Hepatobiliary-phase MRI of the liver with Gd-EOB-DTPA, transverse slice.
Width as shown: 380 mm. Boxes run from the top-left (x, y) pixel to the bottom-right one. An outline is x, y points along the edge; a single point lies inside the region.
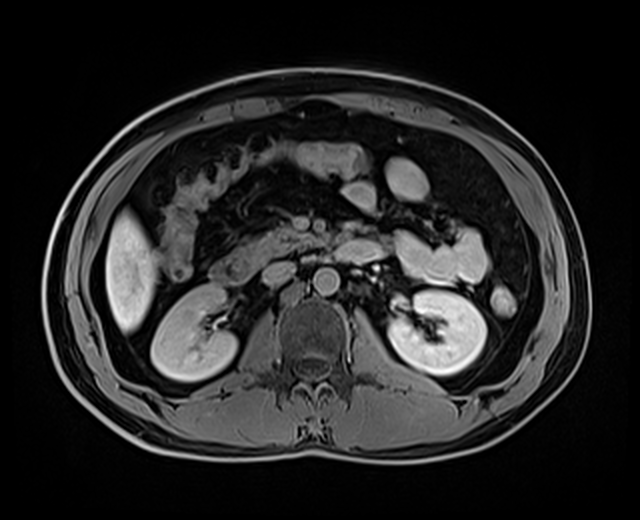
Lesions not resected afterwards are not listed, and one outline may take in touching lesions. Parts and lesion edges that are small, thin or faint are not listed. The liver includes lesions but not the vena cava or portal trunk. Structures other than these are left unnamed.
{"liver": "(106, 216) to (153, 329)", "right paraspinal musculature": "(164, 390) to (309, 443)", "left paraspinal musculature": "(320, 386) to (461, 447)"}